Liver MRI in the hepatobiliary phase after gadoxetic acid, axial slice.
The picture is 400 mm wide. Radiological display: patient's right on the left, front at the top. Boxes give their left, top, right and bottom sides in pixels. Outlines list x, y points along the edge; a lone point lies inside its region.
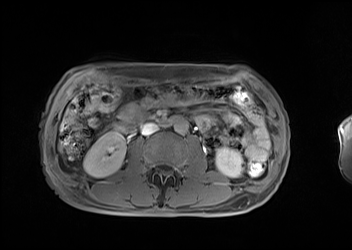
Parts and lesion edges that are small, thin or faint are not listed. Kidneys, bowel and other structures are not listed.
{"right paraspinal musculature": "left=92, top=177, right=158, bottom=206", "left paraspinal musculature": "left=166, top=180, right=229, bottom=206"}